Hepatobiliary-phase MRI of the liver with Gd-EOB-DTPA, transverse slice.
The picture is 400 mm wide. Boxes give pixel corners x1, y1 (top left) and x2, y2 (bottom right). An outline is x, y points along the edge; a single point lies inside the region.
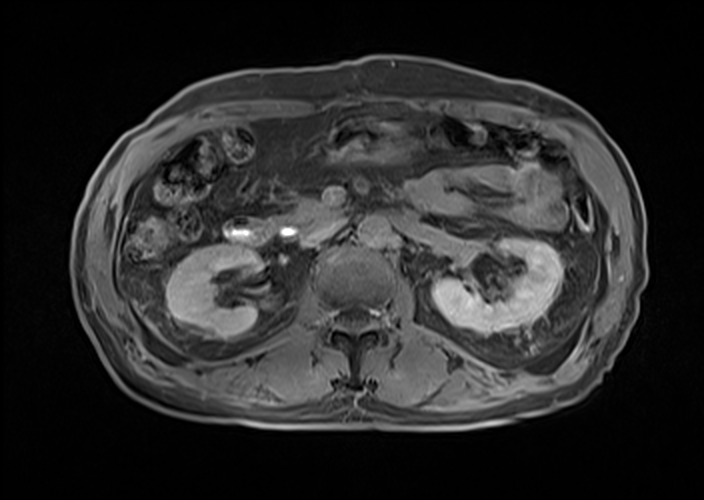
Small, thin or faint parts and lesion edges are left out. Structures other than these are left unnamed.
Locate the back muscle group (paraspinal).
Right back muscle group (paraspinal): outline 294,344 313,350 314,372 326,352 345,358 347,373 339,383 329,378 327,399 288,405 266,391 259,405 246,405 208,385 214,372 242,366 255,370. The left back muscle group (paraspinal) lies at outline 376,348 394,360 406,348 425,348 443,356 450,372 479,370 493,376 501,393 465,407 434,409 430,406 442,395 436,391 417,407 390,407 378,399 378,382 366,377 366,358.